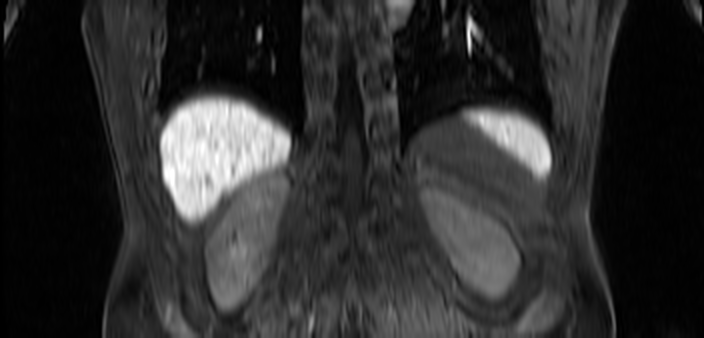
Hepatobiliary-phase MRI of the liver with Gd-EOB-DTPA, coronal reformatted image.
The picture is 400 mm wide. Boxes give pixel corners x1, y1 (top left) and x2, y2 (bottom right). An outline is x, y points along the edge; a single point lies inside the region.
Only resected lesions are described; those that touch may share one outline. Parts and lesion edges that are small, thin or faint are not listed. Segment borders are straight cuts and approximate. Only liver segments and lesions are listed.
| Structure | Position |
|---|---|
| segment II | outline 480,107 483,111 516,111 519,116 530,116 531,120 468,120 470,112 478,111 |
| segment III | outline 468,121 536,121 547,138 551,159 547,172 543,175 543,183 536,178 528,163 521,163 518,157 512,157 510,152 499,147 497,142 491,142 476,126 469,126 |
| segment VI | outline 169,121 272,121 287,133 289,151 284,163 253,173 232,189 223,189 213,209 200,221 185,221 182,212 174,209 174,196 164,178 162,138 |
| segment VII | outline 203,95 226,95 229,100 242,100 245,106 250,106 259,116 266,116 267,120 172,120 179,106 184,106 187,100 200,100 |
No resected lesion lies on this slice.